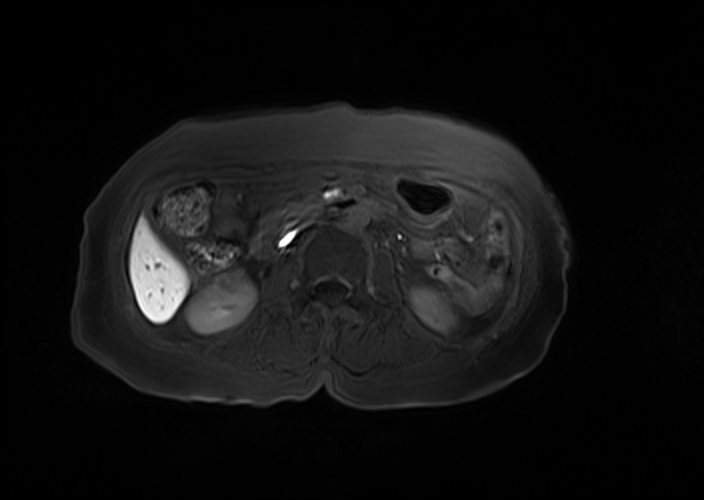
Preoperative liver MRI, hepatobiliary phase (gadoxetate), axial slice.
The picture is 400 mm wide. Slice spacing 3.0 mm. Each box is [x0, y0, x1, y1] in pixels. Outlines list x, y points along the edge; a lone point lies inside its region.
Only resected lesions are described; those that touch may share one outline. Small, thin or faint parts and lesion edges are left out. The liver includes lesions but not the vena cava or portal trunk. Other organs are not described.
The liver occupies [130, 214, 187, 323]. The right paraspinal muscle group (erector spinae) lies at (246, 351). The left paraspinal muscle group (erector spinae) lies at (364, 349).
No resected lesion lies on this slice.